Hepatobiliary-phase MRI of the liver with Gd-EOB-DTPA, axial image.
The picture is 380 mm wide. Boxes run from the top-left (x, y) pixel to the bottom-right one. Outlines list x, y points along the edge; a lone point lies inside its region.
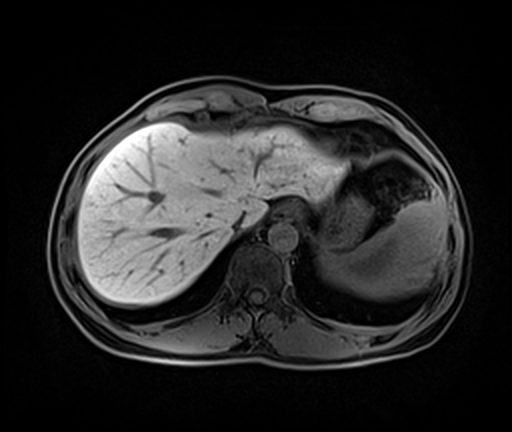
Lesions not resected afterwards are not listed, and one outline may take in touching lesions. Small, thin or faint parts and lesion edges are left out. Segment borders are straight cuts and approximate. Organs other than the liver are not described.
S1 lies at (250, 210). S2: (280, 162). S4 is seen at (203, 158). S7: (141, 269). S8: (131, 192).